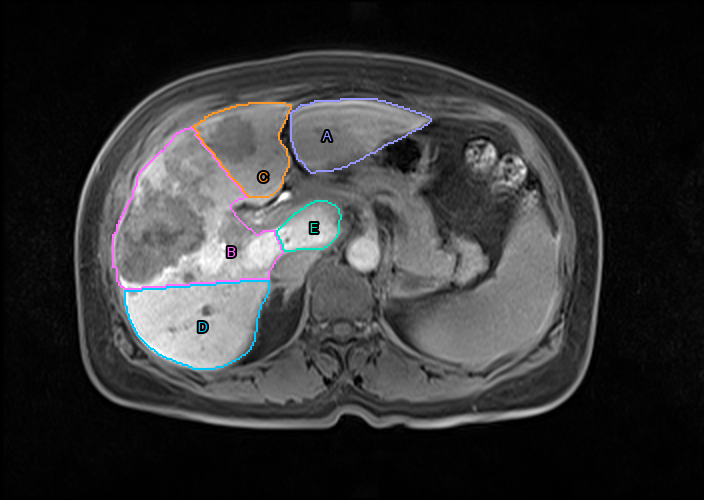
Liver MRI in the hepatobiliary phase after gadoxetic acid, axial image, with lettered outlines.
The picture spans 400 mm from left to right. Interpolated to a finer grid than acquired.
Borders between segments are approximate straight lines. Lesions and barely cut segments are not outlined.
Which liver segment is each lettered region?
A: S3
B: S5
C: S4
D: S6
E: S1